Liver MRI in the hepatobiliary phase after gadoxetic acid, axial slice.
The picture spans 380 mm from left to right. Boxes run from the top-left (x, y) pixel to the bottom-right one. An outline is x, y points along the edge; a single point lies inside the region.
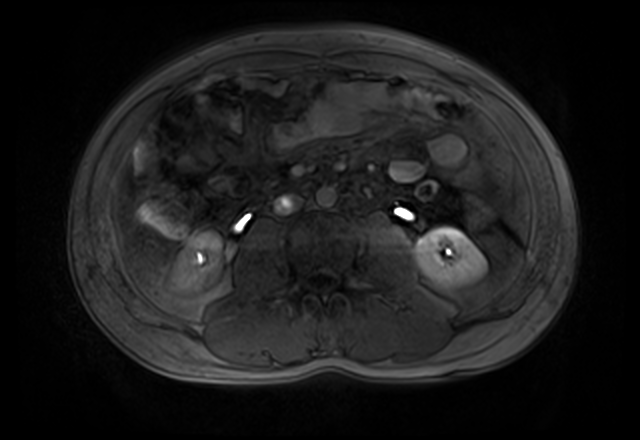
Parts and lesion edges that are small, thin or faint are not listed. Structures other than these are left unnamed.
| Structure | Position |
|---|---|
| right back muscle group (paraspinal) | outline 284,306 291,308 292,322 302,314 315,316 309,357 287,365 277,359 269,365 242,365 208,347 206,326 212,322 |
| left back muscle group (paraspinal) | outline 372,300 389,304 394,312 413,310 439,320 453,330 453,337 441,351 423,359 356,359 340,339 340,316 342,310 353,310 359,316 |